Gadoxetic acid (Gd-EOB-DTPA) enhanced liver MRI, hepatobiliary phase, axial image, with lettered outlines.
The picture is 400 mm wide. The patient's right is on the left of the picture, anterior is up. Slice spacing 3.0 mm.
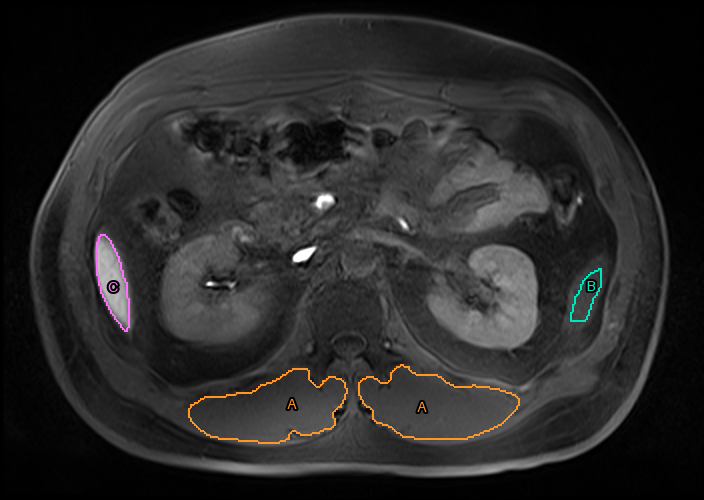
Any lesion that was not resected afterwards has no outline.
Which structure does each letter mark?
A: back muscle group (paraspinal)
B: spleen
C: liver